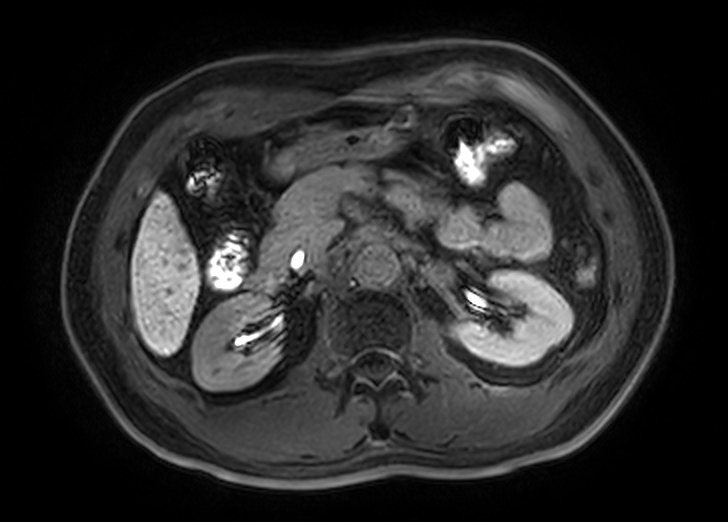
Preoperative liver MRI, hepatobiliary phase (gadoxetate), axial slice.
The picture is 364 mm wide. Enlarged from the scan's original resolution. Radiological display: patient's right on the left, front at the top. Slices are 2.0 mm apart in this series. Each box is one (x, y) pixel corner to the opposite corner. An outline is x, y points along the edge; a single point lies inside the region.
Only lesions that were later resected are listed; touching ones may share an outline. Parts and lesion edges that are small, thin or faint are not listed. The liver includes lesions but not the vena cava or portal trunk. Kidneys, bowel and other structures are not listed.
The liver lies at (132, 194) to (197, 353). The right paraspinal musculature occupies (206, 392) to (371, 459). Left paraspinal musculature: (382, 382) to (543, 447).